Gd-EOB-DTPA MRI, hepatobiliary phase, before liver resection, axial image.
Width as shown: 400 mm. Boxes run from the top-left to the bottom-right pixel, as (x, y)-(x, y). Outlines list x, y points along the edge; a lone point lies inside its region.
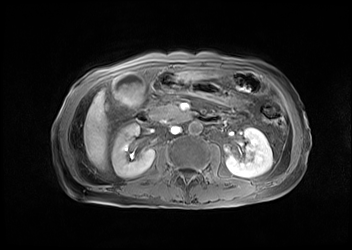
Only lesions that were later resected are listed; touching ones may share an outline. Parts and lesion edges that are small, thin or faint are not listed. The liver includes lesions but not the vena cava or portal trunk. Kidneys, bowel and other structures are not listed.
The liver is seen at outline (102, 89) (104, 89) (105, 93) (104, 116) (107, 129) (107, 167) (105, 169) (99, 169) (91, 162) (84, 141) (84, 124) (88, 110) (94, 97) and point (185, 75). Right paraspinal muscle group (erector spinae): (156, 188). The left paraspinal muscle group (erector spinae) lies at (215, 191).